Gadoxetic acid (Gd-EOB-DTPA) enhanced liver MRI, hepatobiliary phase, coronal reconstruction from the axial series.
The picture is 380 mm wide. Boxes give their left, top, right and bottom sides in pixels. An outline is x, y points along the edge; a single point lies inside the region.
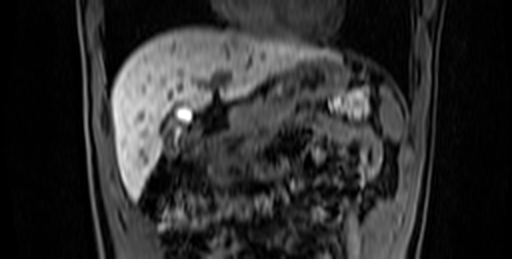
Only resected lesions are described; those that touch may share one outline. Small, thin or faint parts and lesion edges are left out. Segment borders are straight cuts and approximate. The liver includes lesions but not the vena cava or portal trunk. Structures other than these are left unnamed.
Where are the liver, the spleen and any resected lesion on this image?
Liver: outline (173, 28) (296, 40) (331, 49) (339, 59) (306, 60) (228, 100) (220, 90) (232, 78) (217, 72) (205, 86) (211, 94) (207, 104) (173, 104) (165, 114) (159, 156) (137, 197) (130, 197) (116, 152) (116, 78) (136, 49). The spleen is seen at left=380, top=89, right=401, bottom=141.
No resected lesion lies on this slice.